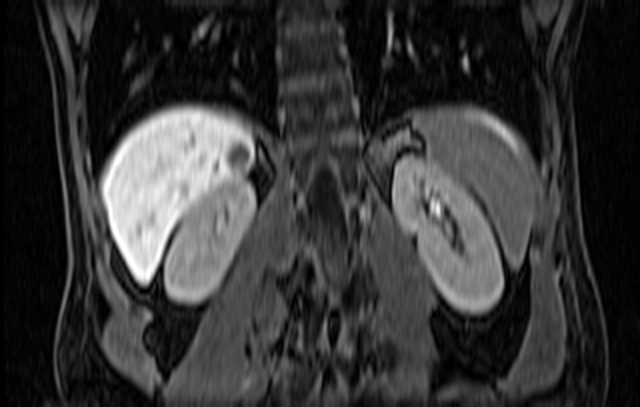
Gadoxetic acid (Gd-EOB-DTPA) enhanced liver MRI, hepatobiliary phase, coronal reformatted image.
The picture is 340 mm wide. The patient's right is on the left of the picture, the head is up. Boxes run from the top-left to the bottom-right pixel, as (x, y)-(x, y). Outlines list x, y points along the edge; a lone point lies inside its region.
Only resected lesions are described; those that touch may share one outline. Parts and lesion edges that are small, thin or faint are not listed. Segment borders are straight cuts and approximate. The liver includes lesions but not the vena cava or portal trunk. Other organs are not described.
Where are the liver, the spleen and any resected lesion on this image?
The liver lies at (104, 107)-(251, 282). Spleen: outline (421, 119) (470, 119) (473, 124) (486, 124) (489, 130) (497, 131) (525, 165) (535, 196) (529, 210) (531, 230) (525, 238) (520, 265) (510, 264) (496, 221) (472, 182) (450, 169) (430, 168) (430, 148) (420, 134). The focal liver lesion lies at (224, 141)-(251, 180), located in segments 6 and 7, 24 mm across on this slice, hypointense to the surrounding liver.